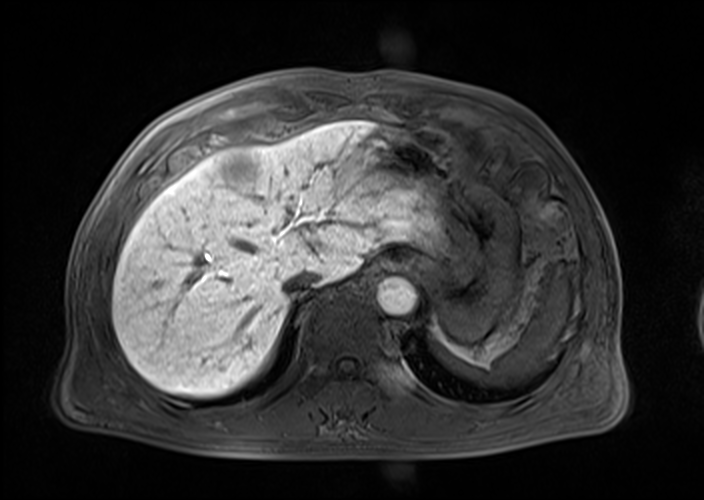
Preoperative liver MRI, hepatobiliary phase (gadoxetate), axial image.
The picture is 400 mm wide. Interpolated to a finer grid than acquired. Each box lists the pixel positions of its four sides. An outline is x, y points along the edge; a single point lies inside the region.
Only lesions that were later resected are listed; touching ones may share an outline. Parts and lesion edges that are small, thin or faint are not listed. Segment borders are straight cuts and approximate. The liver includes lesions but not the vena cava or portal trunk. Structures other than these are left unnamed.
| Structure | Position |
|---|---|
| liver | left=112, top=122, right=439, bottom=395 |
| spleen | outline (554, 284) (561, 284) (561, 291) (565, 292) (565, 313) (561, 314) (557, 333) (525, 373) (504, 377) (503, 373) (498, 373) (498, 358) (520, 345) (522, 334) (534, 323) (536, 316) (542, 315) (546, 302) (550, 301) |
| lesion | left=220, top=150, right=261, bottom=183; lying in segment IV; longest diameter 25 mm here; hypointense relative to the liver |